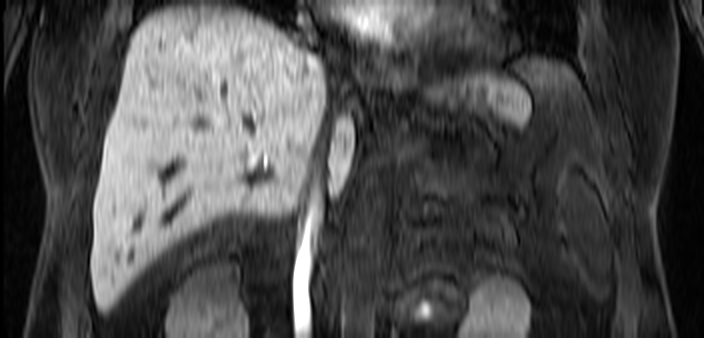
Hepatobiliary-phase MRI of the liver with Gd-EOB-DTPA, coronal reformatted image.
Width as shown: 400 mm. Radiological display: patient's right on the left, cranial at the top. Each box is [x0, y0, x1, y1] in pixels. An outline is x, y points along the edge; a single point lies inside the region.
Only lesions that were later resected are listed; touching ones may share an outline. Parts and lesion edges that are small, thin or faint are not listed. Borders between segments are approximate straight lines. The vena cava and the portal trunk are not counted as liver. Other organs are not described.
The liver occupies box [90, 5, 327, 316] and box [328, 116, 355, 200] and outline 473,79 512,79 519,90 526,90 531,109 525,125 513,126 506,115 497,115 488,105 467,105 464,99 426,98 440,85 470,85. The spleen occupies [560, 180, 607, 268].